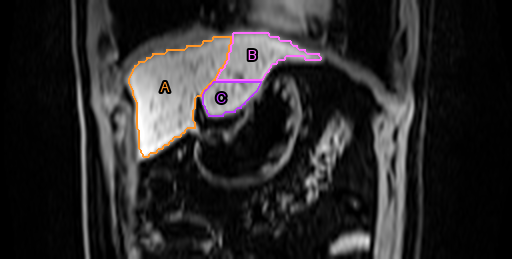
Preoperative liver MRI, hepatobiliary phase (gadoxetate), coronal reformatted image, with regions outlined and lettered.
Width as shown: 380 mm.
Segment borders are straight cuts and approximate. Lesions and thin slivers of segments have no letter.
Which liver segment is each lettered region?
A: S4
B: S2
C: S3